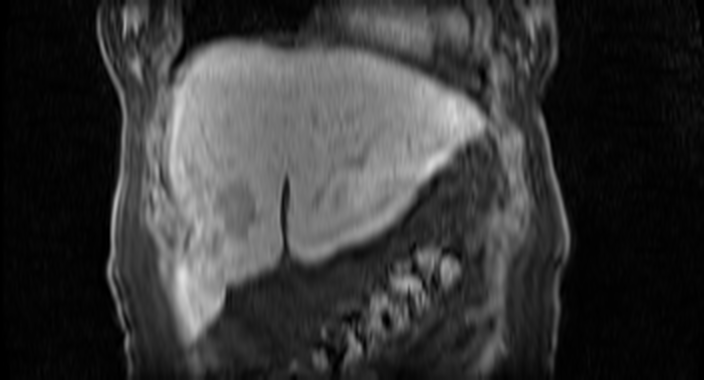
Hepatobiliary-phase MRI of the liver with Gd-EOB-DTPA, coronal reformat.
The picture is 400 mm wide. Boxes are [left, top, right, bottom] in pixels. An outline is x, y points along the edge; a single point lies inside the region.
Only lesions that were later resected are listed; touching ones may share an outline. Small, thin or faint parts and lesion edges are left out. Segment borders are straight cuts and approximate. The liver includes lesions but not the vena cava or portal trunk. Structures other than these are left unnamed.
{"liver": "[166, 42, 485, 342]", "liver lesion": "[182, 164, 261, 284]; located in segment IV, extending into segment V; measuring 73 mm on this slice"}